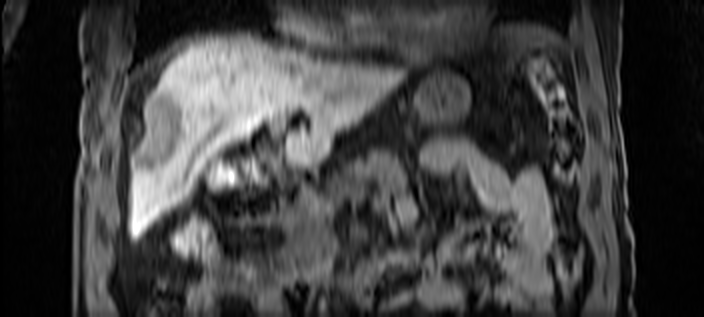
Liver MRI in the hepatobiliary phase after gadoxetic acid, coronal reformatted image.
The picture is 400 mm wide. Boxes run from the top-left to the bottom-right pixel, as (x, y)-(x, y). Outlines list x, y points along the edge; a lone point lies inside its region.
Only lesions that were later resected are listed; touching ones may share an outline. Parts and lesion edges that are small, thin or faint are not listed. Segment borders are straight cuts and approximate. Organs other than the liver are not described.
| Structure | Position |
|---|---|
| Couinaud segment I | outline (303, 127) (309, 127) (311, 132) (326, 132) (331, 137) (329, 151) (320, 163) (291, 163) (286, 157) (290, 133) (300, 132) |
| Couinaud segment II | outline (319, 63) (372, 63) (375, 69) (402, 69) (403, 77) (368, 110) (306, 110) (318, 88) |
| Couinaud segment III | outline (306, 111) (363, 111) (363, 114) (356, 121) (350, 121) (348, 126) (339, 126) (329, 136) (326, 131) (310, 130) |
| Couinaud segment IV | outline (216, 37) (252, 37) (255, 42) (264, 42) (267, 48) (279, 48) (281, 53) (314, 58) (317, 88) (305, 110) (267, 115) (248, 136) (227, 142) (216, 130) |
| Couinaud segment V | outline (143, 142) (223, 143) (227, 151) (215, 152) (213, 157) (205, 159) (189, 194) (182, 200) (161, 210) (143, 231) (132, 231) (132, 149) |
| Couinaud segment VIII | outline (199, 37) (215, 37) (215, 130) (225, 141) (145, 142) (142, 135) (146, 130) (144, 101) (149, 100) (158, 88) (172, 59) (184, 53) (188, 43) (196, 42) |
| focal liver lesion | outline (151, 95) (176, 95) (181, 101) (187, 117) (185, 141) (169, 159) (166, 173) (135, 173) (132, 154) (140, 151) (144, 141) (144, 101); lying in Couinaud segment VIII, extending into Couinaud segment V; longest diameter 50 mm here; hypointense to the surrounding liver |